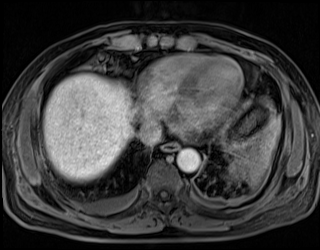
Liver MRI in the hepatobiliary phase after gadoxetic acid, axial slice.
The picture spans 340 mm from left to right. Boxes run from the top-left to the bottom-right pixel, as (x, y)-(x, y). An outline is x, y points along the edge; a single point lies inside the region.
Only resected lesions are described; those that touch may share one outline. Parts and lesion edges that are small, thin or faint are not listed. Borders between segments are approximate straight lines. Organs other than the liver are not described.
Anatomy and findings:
- Couinaud segment IV: outline (83, 74) (96, 76) (109, 83) (118, 85) (124, 90) (128, 102) (129, 128) (113, 121) (57, 87) (66, 79)
- Couinaud segment VII: outline (123, 140) (125, 140) (125, 142) (112, 161) (98, 174) (83, 179) (71, 178) (63, 174) (53, 163) (47, 148) (47, 145)
- Couinaud segment VIII: outline (56, 88) (69, 94) (113, 122) (128, 129) (129, 133) (126, 139) (47, 144) (44, 131) (45, 111) (48, 101)